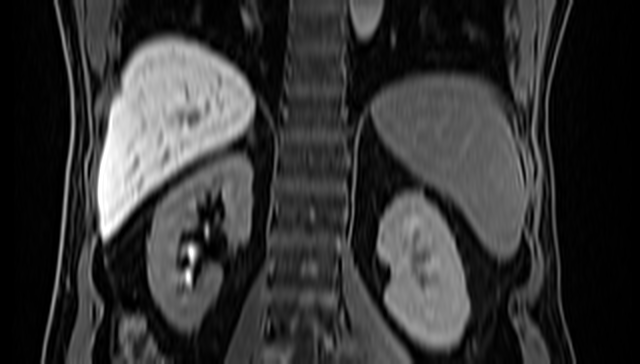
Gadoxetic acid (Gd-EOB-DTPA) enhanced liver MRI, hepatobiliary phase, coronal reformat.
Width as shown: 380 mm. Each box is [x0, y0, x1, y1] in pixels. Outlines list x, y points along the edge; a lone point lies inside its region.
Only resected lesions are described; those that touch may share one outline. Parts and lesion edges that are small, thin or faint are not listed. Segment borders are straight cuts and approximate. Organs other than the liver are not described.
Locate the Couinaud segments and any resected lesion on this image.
Segment VI (right posterior section, inferior) occupies outline 108,126 246,126 247,130 236,141 230,141 228,146 203,151 190,166 175,171 139,203 125,226 119,226 105,242 98,221 100,208 96,188. Segment VII (right posterior section, superior) lies at [108, 40, 251, 126].
No resected lesion lies on this slice.